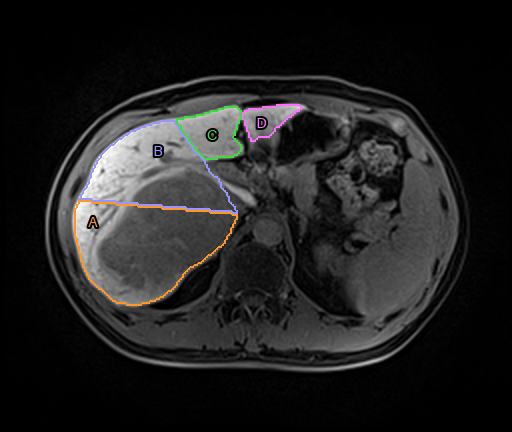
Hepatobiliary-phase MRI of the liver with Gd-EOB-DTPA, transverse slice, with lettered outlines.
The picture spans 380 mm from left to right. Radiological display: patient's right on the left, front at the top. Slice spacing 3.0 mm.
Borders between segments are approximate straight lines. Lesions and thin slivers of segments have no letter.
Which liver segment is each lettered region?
A: segment VII (right posterior section, superior)
B: segment VIII (right anterior section, superior)
C: segment IV (left medial section)
D: segment III (left lateral section, inferior)